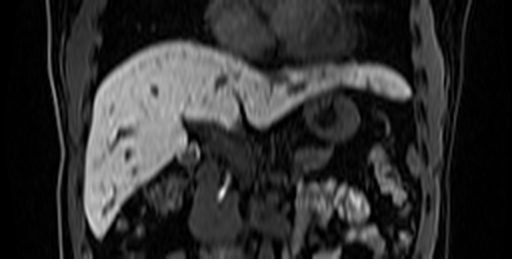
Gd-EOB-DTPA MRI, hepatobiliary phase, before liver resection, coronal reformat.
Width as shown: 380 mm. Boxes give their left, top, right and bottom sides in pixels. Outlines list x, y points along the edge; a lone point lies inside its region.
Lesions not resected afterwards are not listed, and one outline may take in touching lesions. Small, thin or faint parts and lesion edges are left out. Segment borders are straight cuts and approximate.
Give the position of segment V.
Outline (88, 146) (185, 148) (176, 149) (168, 165) (149, 177) (144, 185) (137, 185) (131, 193) (127, 193) (123, 205) (113, 211) (109, 229) (102, 238) (95, 238) (86, 221) (88, 215) (82, 209) (86, 189) (84, 183) (88, 172).
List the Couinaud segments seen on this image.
Segments I, II, III, IV, V and VIII.
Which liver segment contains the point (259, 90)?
Segment II.